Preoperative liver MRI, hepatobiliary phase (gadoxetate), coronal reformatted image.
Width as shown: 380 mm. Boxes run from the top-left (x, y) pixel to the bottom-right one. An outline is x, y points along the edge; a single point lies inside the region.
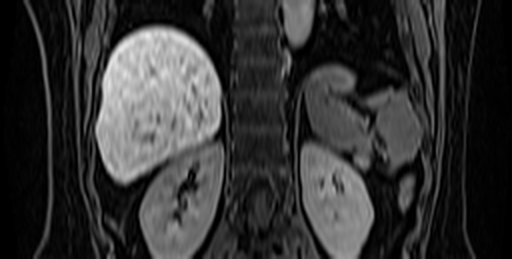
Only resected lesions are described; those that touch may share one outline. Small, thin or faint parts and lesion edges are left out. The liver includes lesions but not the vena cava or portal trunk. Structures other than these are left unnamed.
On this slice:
- Liver: outline 143,28 174,28 176,32 184,32 203,49 215,69 219,82 219,124 215,132 200,145 190,145 188,149 170,153 168,157 156,165 151,165 130,181 117,181 104,164 96,136 96,126 104,99 104,78 110,57 118,45 127,36 131,36 133,32 141,32
- Spleen: outline 311,81 325,82 315,86 321,90 319,95 328,105 338,105 359,134 371,138 367,142 370,149 333,145 312,132 306,99 and outline 387,89 393,93 405,90 407,104 411,112 417,114 415,120 421,126 421,144 417,152 406,161 395,164 386,138 378,128 378,110 370,104 371,97
No lesion that was later resected is cut by this slice.